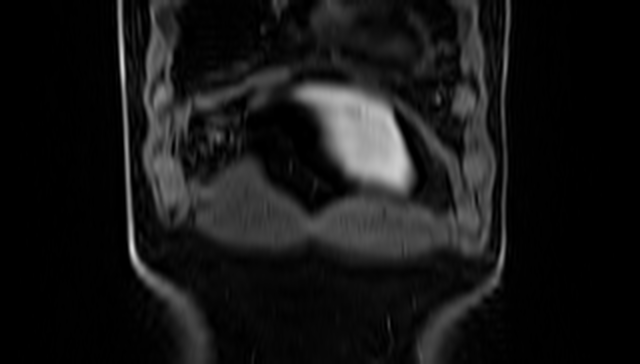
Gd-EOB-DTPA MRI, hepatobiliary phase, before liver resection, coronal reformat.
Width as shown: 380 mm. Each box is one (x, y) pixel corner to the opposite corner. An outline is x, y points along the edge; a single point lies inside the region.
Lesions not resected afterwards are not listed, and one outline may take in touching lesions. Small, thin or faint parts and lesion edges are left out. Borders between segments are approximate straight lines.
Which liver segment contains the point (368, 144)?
Couinaud segment III.
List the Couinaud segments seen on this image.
Couinaud segments II and III.